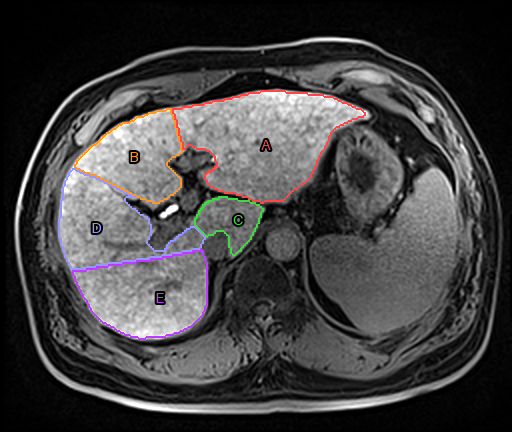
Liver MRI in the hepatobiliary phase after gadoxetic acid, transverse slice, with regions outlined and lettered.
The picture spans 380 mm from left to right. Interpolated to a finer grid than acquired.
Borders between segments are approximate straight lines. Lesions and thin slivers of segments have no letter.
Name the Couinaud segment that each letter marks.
A: segment III (left lateral section, inferior)
B: segment IV (left medial section)
C: segment I (caudate lobe)
D: segment V (right anterior section, inferior)
E: segment VI (right posterior section, inferior)